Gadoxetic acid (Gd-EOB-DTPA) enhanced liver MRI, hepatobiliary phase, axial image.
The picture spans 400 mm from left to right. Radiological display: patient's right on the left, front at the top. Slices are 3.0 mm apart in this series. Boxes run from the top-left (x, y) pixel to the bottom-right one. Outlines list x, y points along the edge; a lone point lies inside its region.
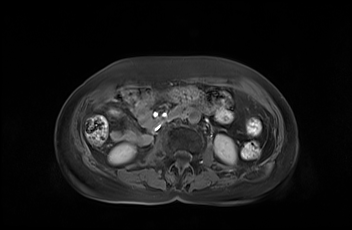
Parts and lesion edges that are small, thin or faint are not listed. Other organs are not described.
The right paraspinal muscle group lies at (118, 168) to (173, 188). Left paraspinal muscle group: (185, 170) to (235, 190).